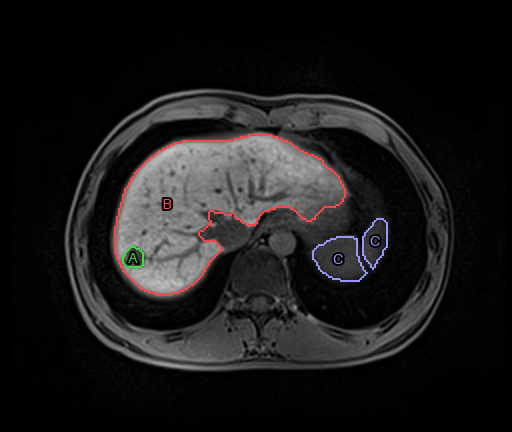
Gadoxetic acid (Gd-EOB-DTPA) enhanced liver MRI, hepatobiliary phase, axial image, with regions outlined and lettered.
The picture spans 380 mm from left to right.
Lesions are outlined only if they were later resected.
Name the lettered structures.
A: focal liver lesion (later resected)
B: liver
C: spleen